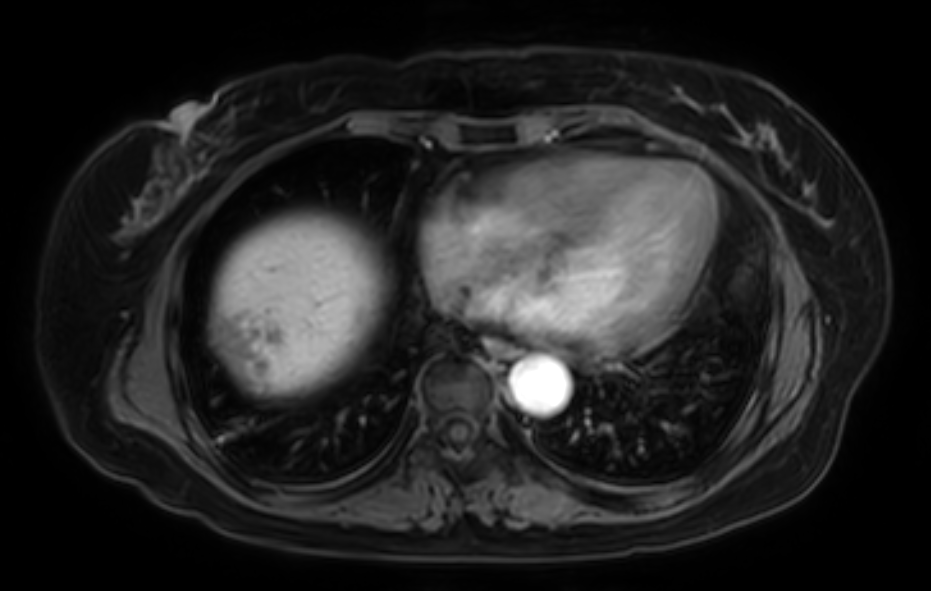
Hepatobiliary-phase MRI of the liver with Gd-EOB-DTPA: 7 axial images, cranial to caudal.
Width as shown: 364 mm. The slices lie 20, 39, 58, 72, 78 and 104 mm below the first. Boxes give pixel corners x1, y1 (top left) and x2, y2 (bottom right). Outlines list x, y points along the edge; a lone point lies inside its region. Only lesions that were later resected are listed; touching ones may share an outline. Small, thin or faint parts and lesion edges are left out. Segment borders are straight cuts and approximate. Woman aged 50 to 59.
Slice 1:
Shows Couinaud segments IV, VII and VIII. Focal liver lesion 1 at x1=208 y1=311 x2=287 y2=396, located in Couinaud segment VIII, partly also Couinaud segment VII, 36 mm across on this slice.
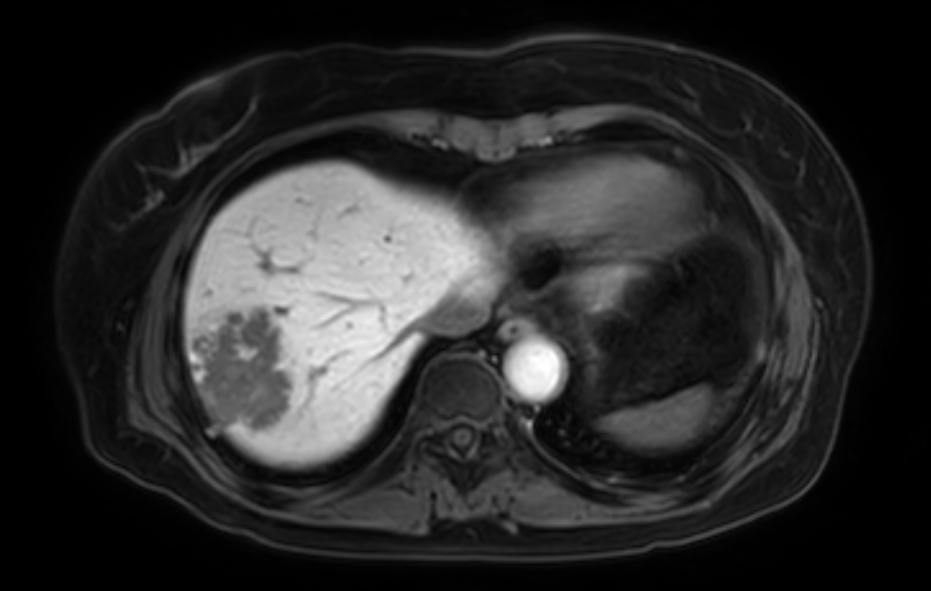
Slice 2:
Shows Couinaud segments II, IV, VII and VIII. Focal liver lesion 1 at x1=191 y1=305 x2=294 y2=436, in Couinaud segments VII and VIII, longest diameter 52 mm here, hypointense relative to the liver.
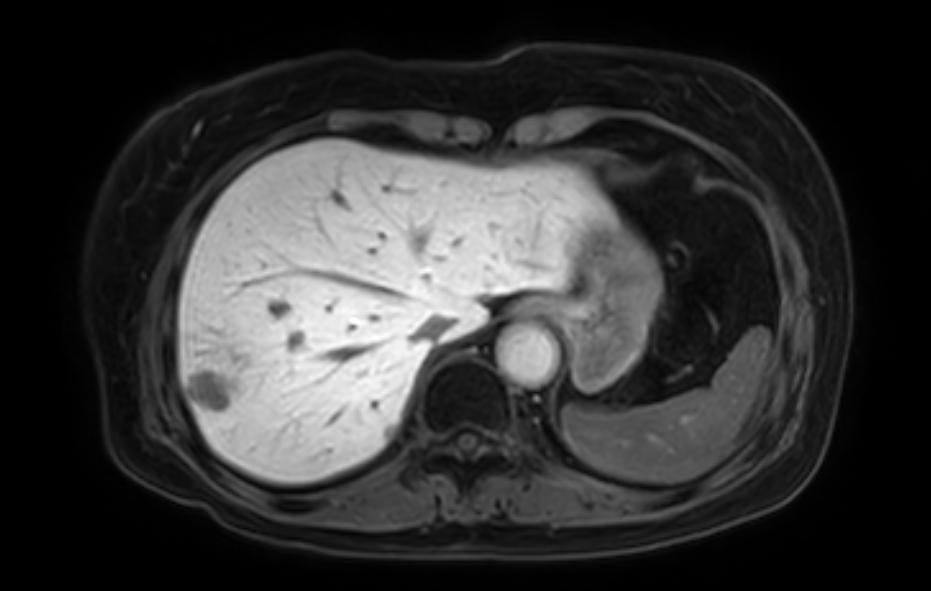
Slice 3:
Shows Couinaud segments I, II, IV, VII and VIII. Focal liver lesion 1 at x1=187 y1=369 x2=237 y2=411, in Couinaud segment VII, 21 mm across on this slice, hypointense to the surrounding liver.
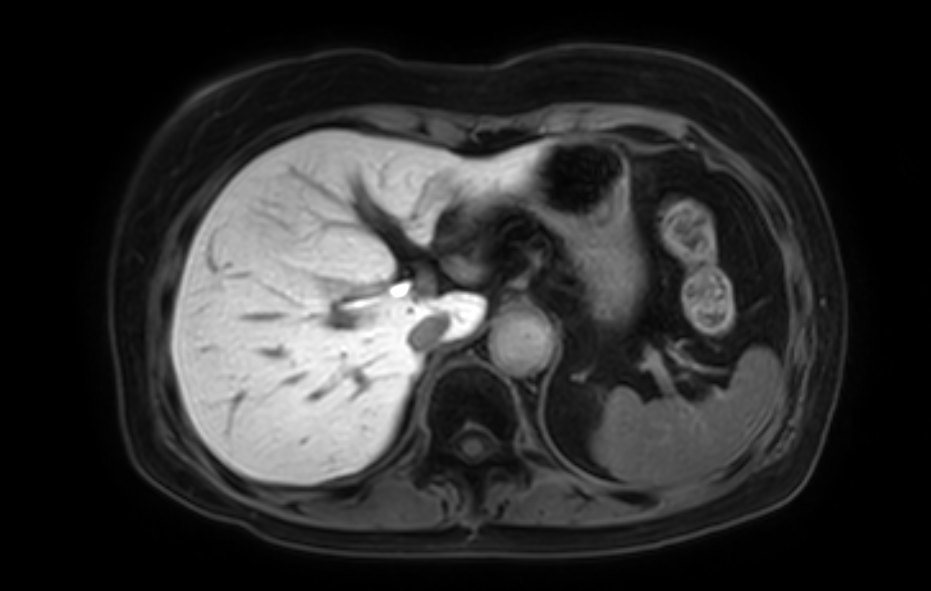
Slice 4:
Shows Couinaud segments I, III, IV, VII and VIII.
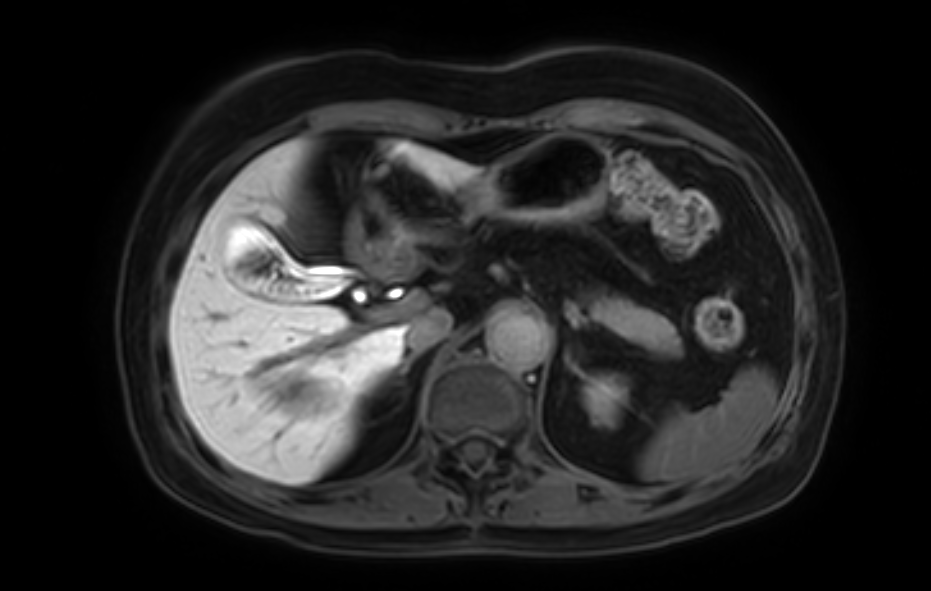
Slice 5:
Shows Couinaud segments III, IV, V and VI. Focal liver lesion 2 at x1=243 y1=369 x2=344 y2=422, lying in Couinaud segment VI, measuring 41 mm on this slice.
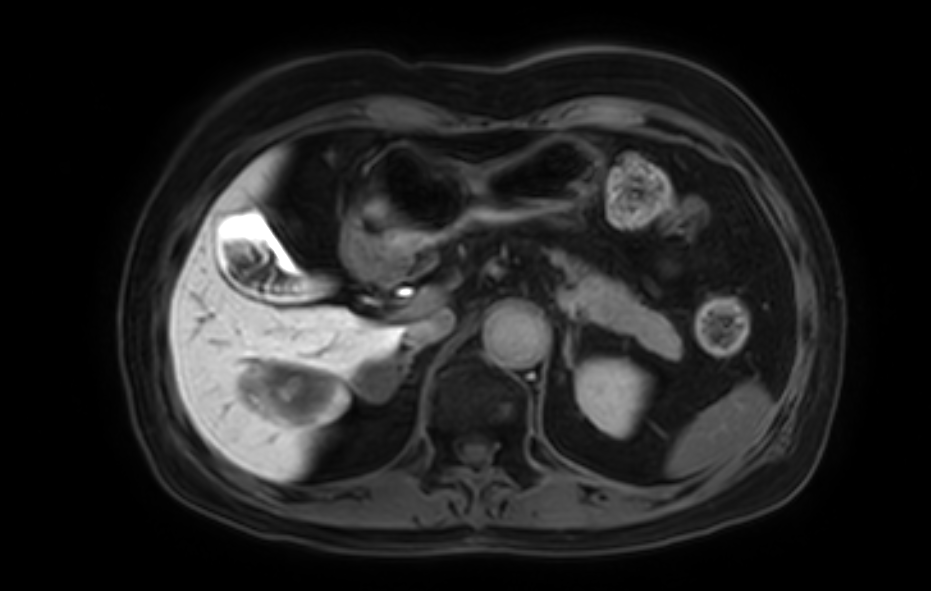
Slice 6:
Shows Couinaud segments IV, V and VI. Focal liver lesion 2 at x1=237 y1=355 x2=350 y2=427, in Couinaud segment VI, 46 mm across on this slice, darker than the surrounding parenchyma.
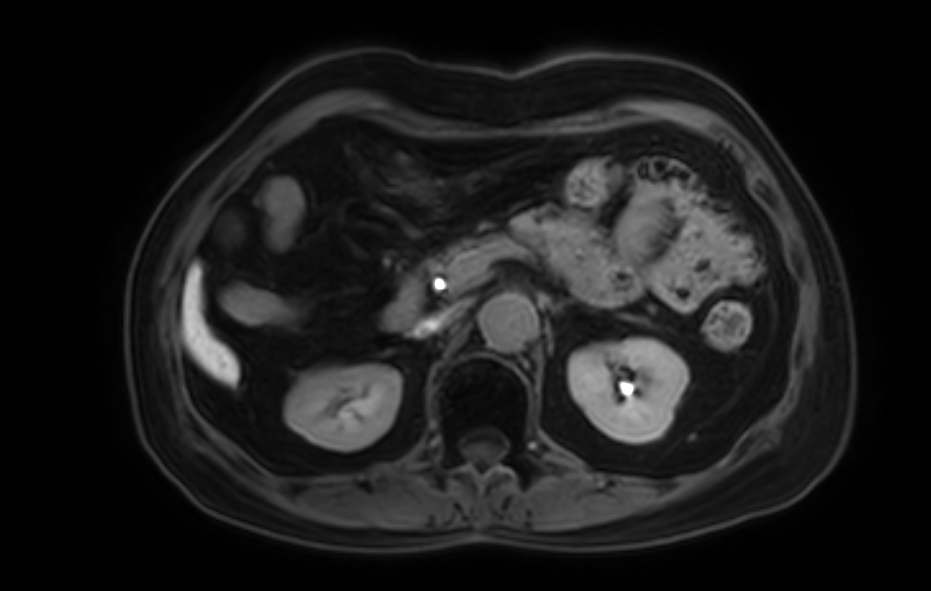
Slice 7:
Shows the liver.
Impression: focal liver lesion 1 in Couinaud segments VII and VIII, up to 52 mm across; focal liver lesion 2, up to 47 mm across; later resected. Histology of the resected specimen: hepatic metastasis.